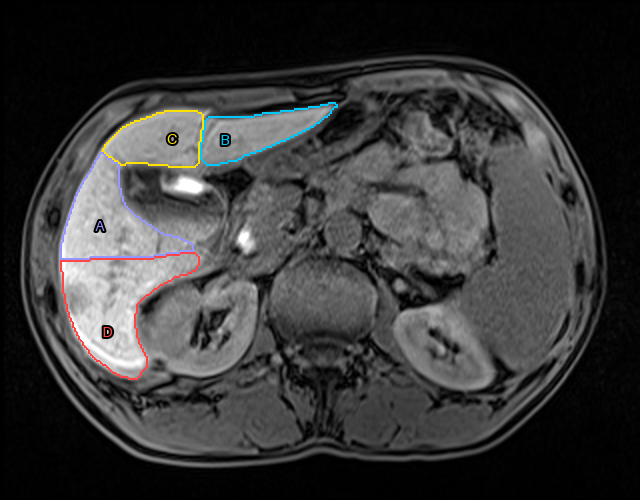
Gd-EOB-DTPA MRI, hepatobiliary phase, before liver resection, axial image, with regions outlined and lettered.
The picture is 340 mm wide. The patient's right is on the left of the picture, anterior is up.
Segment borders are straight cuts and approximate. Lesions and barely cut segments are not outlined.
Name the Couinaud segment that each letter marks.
A: segment V (right anterior section, inferior)
B: segment III (left lateral section, inferior)
C: segment IV (left medial section)
D: segment VI (right posterior section, inferior)